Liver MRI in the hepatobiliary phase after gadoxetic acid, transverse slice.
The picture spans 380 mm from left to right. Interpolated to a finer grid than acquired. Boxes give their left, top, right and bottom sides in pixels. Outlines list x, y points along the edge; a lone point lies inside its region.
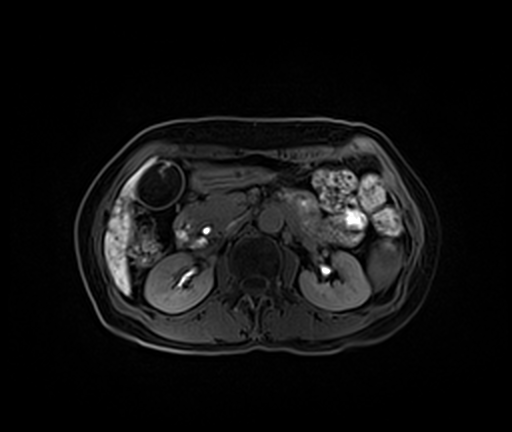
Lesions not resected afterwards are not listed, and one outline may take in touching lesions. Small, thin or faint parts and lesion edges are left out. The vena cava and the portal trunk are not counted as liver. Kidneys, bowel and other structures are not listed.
The liver occupies left=106, top=210, right=129, bottom=293. The spleen occupies left=370, top=252, right=399, bottom=287. Right back muscle group (paraspinal): left=152, top=304, right=249, bottom=343. The left back muscle group (paraspinal) occupies left=264, top=304, right=363, bottom=339.
No resected lesion lies on this slice.